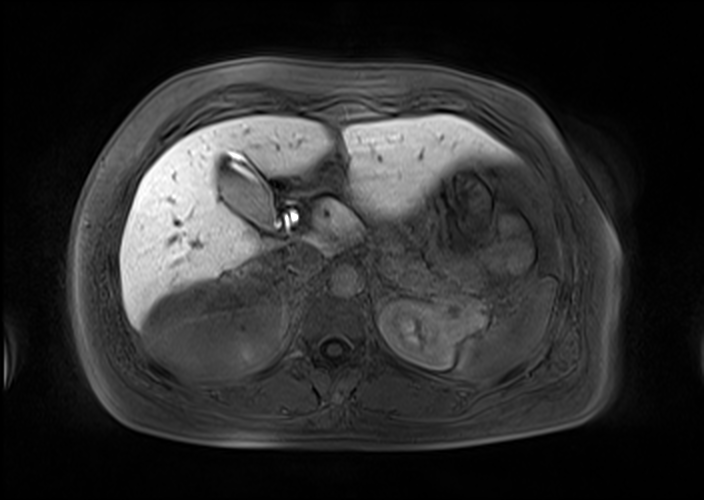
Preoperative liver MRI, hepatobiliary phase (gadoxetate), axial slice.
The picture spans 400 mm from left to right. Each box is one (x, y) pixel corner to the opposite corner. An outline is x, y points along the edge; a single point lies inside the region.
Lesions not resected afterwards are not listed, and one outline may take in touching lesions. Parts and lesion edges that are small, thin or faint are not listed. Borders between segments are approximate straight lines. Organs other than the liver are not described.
Segment I (caudate lobe) lies at outline 324,198 333,198 349,208 363,228 359,239 348,241 331,255 326,255 323,249 304,237 312,231 318,202. Segment III (left lateral section, inferior) lies at outline 426,114 455,114 477,124 511,150 517,161 460,161 446,169 413,207 397,215 376,217 358,209 348,191 348,156 340,132 350,124 417,118. Segment IV (left medial section) is seen at outline 242,116 285,116 317,122 327,132 329,145 317,161 299,171 268,173 258,169 247,155 235,149 218,149 212,153 194,131 210,122. Segment V (right anterior section, inferior) lies at outline 190,130 211,152 205,172 211,195 237,218 253,241 128,215 144,172 170,144. Segment VI (right posterior section, inferior) occupies outline 126,216 255,242 259,246 257,257 269,264 271,275 285,286 287,325 281,349 265,365 233,377 200,381 172,373 144,345 126,315 118,275 118,248. The lesion lies at outline 250,256 263,258 269,264 271,275 285,286 287,325 281,349 265,365 233,377 200,381 172,373 142,339 138,320 146,304 178,282 237,266, located in segment VI, measuring 87 mm on this slice, hypointense relative to the liver.